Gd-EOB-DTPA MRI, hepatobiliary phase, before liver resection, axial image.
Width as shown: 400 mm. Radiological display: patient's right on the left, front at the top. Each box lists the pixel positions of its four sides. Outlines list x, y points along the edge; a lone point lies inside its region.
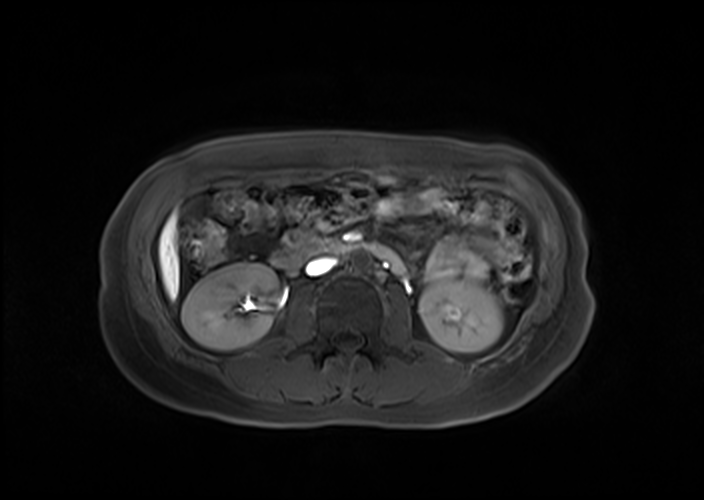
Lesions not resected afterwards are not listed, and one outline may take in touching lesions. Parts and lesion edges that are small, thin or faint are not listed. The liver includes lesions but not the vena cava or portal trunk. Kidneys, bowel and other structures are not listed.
{"liver": "outline (172, 208) (177, 212) (175, 245) (179, 254) (179, 291) (175, 301) (172, 301) (166, 293) (166, 286) (160, 269) (160, 236)", "right paraspinal muscle group (erector spinae)": "outline (256, 356) (282, 360) (309, 356) (314, 370) (324, 364) (333, 366) (343, 378) (343, 385) (319, 403) (287, 397) (283, 401) (250, 397) (228, 385) (224, 366) (238, 358)", "left paraspinal muscle group (erector spinae)": "(399, 381)"}
No resected lesion lies on this slice.